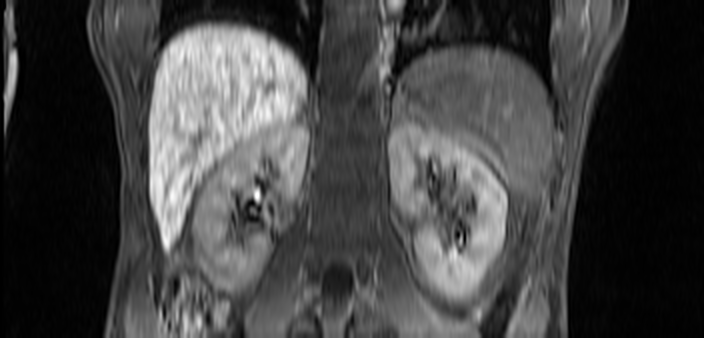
Hepatobiliary-phase MRI of the liver with Gd-EOB-DTPA, coronal reformat.
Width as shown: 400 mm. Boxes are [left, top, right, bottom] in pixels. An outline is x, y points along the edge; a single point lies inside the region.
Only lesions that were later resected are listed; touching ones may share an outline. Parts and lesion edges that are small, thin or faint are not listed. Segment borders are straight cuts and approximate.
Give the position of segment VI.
Outline 150,121 282,121 283,125 265,126 260,136 247,136 244,142 234,142 203,170 201,178 195,180 193,194 185,207 185,225 179,228 171,252 164,252 162,233 158,230 150,199.
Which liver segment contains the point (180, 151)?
Segment VI.
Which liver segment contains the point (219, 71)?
Segment VII.
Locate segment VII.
Outline 203,21 236,21 238,26 252,26 255,32 264,32 293,54 305,75 305,93 287,120 150,120 156,75 166,48 181,32 188,32 191,26 201,26.
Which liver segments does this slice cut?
Segments VI and VII.